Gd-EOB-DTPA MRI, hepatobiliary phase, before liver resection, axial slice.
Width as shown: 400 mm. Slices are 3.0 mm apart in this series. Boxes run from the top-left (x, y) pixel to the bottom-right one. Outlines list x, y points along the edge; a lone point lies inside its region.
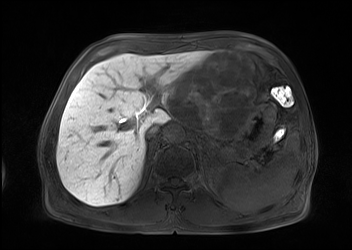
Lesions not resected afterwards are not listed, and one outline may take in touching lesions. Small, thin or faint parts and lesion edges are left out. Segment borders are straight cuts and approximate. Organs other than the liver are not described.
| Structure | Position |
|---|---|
| S1 | outline 156,109 161,109 165,111 169,116 169,119 163,124 146,125 143,122 144,119 150,112 |
| S2 | outline 229,48 236,50 252,62 254,68 255,95 250,112 243,126 232,137 218,139 204,135 203,133 174,121 160,101 159,87 146,70 144,54 169,54 189,50 |
| S4 | outline 122,52 143,54 143,63 148,74 139,83 139,89 144,98 142,106 134,114 80,81 83,75 94,64 |
| S7 | outline 138,139 143,139 145,144 140,177 134,191 122,201 104,205 91,205 76,197 62,182 56,165 57,153 |
| S8 | outline 78,82 81,82 138,117 146,126 143,138 55,153 60,119 69,95 |
| liver lesion | outline 217,50 231,50 236,54 244,55 252,62 254,68 255,95 250,112 239,129 227,138 213,137 203,130 192,129 168,114 163,106 163,99 168,91 170,81 208,53; lying in S2; longest diameter 112 mm here; hypointense relative to the liver |